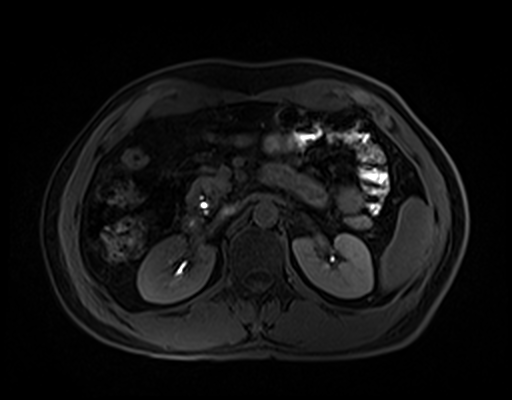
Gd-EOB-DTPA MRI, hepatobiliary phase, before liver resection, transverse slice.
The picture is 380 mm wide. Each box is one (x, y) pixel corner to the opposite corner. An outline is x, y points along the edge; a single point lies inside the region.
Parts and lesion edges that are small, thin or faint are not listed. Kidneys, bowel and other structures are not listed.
{"spleen": "(382, 200) to (429, 287)", "right paraspinal muscle group (erector spinae)": "(134, 300) to (257, 347)", "left paraspinal muscle group (erector spinae)": "(264, 300) to (387, 347)"}